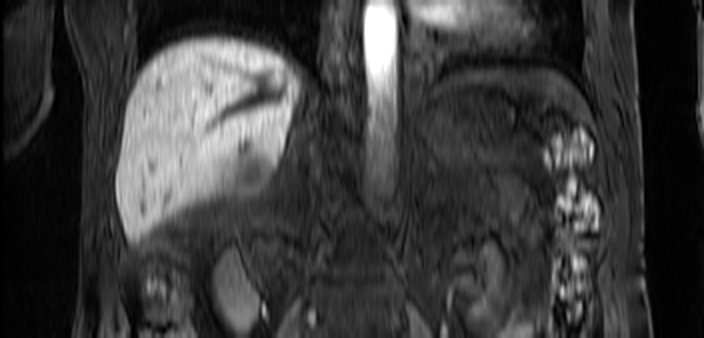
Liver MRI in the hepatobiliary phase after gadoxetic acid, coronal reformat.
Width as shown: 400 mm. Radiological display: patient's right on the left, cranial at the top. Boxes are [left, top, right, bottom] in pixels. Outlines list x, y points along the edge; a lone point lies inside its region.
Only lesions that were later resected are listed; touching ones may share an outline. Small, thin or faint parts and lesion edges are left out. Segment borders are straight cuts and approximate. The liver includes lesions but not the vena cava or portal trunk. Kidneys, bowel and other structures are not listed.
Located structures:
- Liver: outline 191,37 232,37 235,42 252,42 255,48 276,53 297,75 299,93 267,186 271,194 249,194 246,200 209,200 206,205 173,210 133,247 116,199 128,101 152,59 175,42 188,42
- Liver lesion: outline 241,164 258,164 261,170 261,178 256,179 254,184 243,184 241,179 236,178 236,175 240,172; lying in Couinaud segment VI; longest diameter 15 mm here; hypointense relative to the liver